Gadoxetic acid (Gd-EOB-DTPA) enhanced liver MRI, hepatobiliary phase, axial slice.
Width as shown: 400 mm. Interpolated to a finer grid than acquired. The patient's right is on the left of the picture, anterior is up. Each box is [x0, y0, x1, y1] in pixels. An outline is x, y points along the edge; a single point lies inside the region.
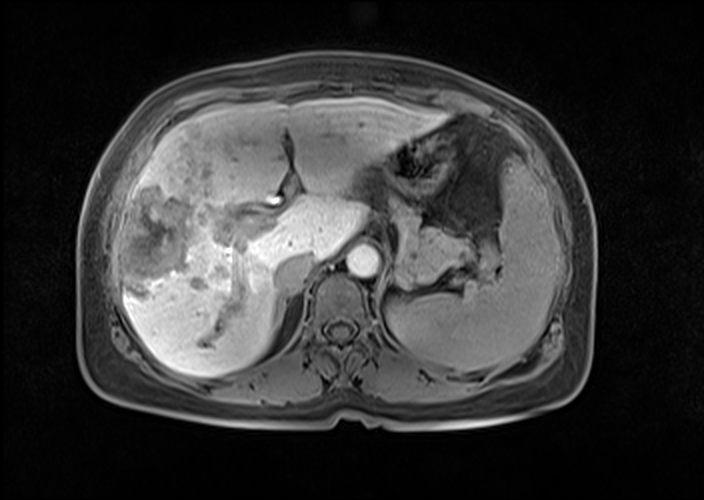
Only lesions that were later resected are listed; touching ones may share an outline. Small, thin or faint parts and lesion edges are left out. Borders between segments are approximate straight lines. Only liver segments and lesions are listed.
S1 is seen at (315, 224). S3: (337, 137). S4 is seen at (246, 139). S5 is seen at (177, 230). S6 is seen at (202, 330). The hepatic lesion is seen at outline 194,118 208,134 233,136 243,157 232,161 225,149 207,150 211,191 191,208 193,229 183,263 140,303 126,293 122,275 122,216 144,184 166,187 164,162 172,140, lying in S5, extending into S4, longest diameter 110 mm here.